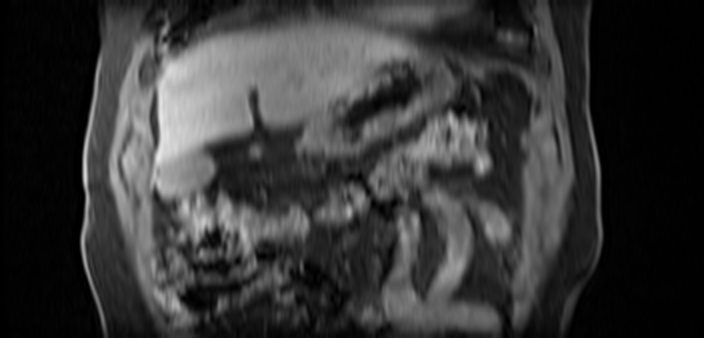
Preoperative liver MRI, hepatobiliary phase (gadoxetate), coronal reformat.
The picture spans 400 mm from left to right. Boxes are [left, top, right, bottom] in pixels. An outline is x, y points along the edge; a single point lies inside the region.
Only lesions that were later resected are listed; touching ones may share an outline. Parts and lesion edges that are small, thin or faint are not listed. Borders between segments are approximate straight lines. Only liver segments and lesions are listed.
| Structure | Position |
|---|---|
| Couinaud segment II | [272, 21, 415, 84] |
| Couinaud segment III | [258, 84, 361, 126] |
| Couinaud segment IV | [158, 32, 273, 157] |
| Couinaud segment V | [158, 137, 179, 163] |